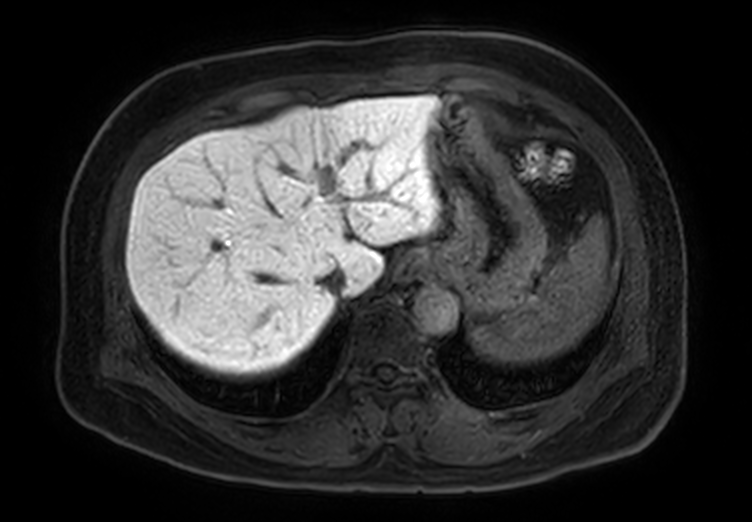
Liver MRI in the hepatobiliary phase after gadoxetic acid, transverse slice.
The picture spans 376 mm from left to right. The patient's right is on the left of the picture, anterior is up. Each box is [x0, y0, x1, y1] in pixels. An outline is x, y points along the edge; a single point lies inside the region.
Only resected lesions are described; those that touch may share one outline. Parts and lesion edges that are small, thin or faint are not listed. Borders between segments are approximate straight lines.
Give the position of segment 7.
[130, 276, 333, 371].
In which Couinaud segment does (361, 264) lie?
Segment 1.
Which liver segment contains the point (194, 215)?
Segment 8.
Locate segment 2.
Outline 408,96 429,96 437,102 423,138 435,215 429,229 372,247 348,233 334,185 336,176 330,169 322,110 354,100.
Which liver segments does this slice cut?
Segments 1, 2, 4, 7 and 8.